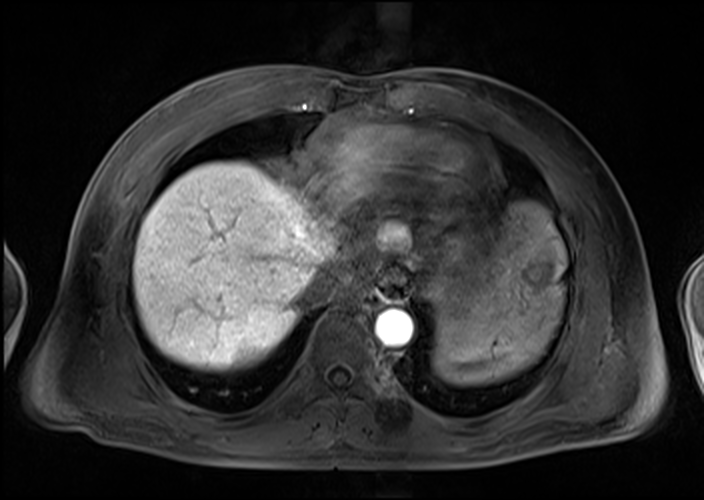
Liver MRI in the hepatobiliary phase after gadoxetic acid, transverse slice.
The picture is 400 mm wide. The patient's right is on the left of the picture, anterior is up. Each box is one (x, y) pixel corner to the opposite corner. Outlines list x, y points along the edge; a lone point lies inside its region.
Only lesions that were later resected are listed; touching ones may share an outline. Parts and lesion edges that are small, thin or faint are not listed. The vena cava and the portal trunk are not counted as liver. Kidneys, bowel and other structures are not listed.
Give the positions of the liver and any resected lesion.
The liver is seen at outline 216,162 241,162 257,168 301,204 327,244 325,255 311,264 307,283 289,300 295,319 287,333 261,361 231,371 186,363 164,353 144,327 134,285 136,244 146,216 160,196 184,174. The hepatic lesion lies at outline 246,344 255,344 261,348 261,353 259,354 257,361 255,363 250,363 249,365 232,363 232,358 234,357 236,350 242,346 245,346, 19 mm across on this slice, hypointense to the surrounding liver.